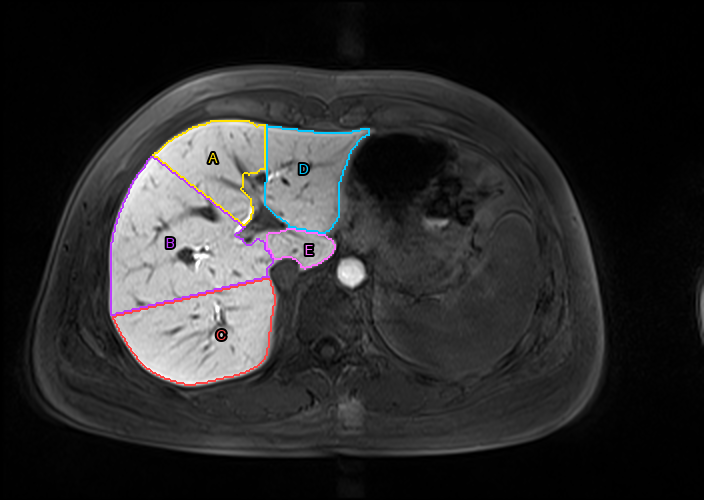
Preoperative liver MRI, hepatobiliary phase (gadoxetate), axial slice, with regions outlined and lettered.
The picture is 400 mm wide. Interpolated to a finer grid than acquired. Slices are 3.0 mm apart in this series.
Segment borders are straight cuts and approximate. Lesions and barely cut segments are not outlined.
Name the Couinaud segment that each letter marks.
A: segment 4
B: segment 8
C: segment 7
D: segment 3
E: segment 1